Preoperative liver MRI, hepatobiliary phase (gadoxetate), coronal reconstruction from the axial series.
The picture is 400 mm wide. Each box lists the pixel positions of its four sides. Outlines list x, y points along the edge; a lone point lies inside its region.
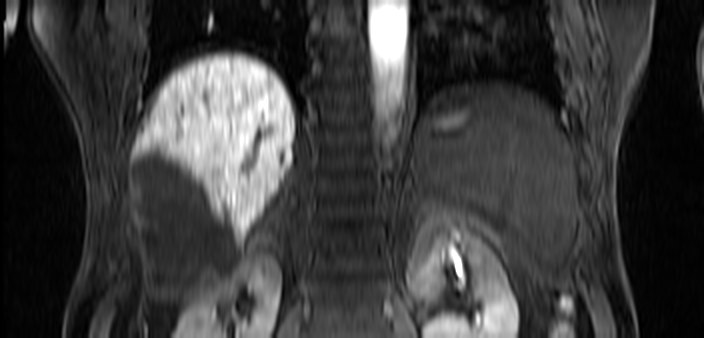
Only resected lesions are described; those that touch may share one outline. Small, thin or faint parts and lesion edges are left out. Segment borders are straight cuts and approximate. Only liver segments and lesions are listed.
{"segment VI (right posterior section, inferior)": "(195, 207)", "segment VII (right posterior section, superior)": "(215, 102)", "liver lesion": "left=128, top=143, right=243, bottom=300; in segment VI; 91 mm across on this slice; hypointense to the surrounding liver"}